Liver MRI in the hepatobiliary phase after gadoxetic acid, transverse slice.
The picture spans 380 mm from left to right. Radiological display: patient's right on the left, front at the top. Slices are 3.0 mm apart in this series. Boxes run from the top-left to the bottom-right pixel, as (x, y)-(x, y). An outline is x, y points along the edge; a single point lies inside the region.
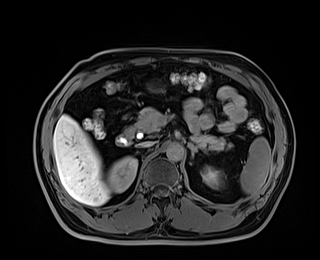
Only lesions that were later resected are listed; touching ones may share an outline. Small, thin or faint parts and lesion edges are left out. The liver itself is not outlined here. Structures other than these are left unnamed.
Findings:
- Spleen: outline (260, 139) (264, 140) (267, 144) (269, 149) (269, 162) (262, 184) (255, 191) (247, 191) (242, 185) (242, 172) (249, 161) (251, 147)
- Right paraspinal muscle group (erector spinae): outline (139, 200) (144, 202) (145, 208) (151, 207) (154, 204) (158, 210) (159, 215) (155, 218) (151, 217) (152, 223) (150, 226) (139, 228) (110, 228) (98, 222) (97, 219) (100, 219) (103, 215) (111, 217) (114, 213) (129, 207)
- Left paraspinal muscle group (erector spinae): outline (182, 199) (188, 200) (210, 216) (214, 216) (218, 213) (227, 213) (232, 216) (232, 219) (220, 226) (208, 228) (183, 228) (176, 226) (172, 223) (172, 219) (169, 218) (166, 214) (166, 208) (171, 204) (179, 209)